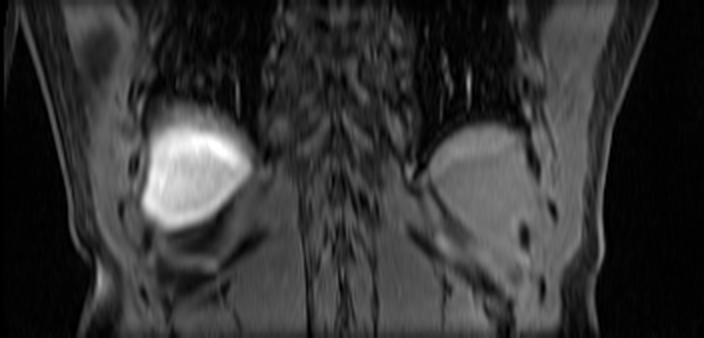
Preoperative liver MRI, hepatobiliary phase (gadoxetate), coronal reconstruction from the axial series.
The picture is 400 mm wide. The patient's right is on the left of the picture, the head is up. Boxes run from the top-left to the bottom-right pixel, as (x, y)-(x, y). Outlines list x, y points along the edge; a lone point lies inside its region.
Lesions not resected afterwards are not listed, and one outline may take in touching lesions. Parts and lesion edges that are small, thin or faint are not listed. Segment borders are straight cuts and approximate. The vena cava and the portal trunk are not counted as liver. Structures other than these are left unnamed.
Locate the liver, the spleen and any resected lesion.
The liver lies at (142, 116)-(253, 226). The spleen occupies (432, 127)-(533, 237).
No resected lesion lies on this slice.